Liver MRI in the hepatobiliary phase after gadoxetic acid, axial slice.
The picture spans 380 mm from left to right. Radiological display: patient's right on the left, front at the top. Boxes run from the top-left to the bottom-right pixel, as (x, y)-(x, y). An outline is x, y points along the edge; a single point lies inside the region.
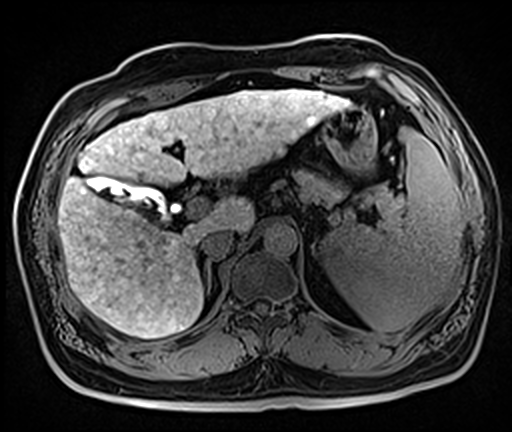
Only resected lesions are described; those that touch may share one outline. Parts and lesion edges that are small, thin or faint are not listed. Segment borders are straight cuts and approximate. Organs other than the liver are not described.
Segment I occupies (200, 198)-(253, 233). Segment III: (164, 90)-(349, 175). Segment IV is seen at (80, 112)-(185, 183). Segment V occupies outline (70, 178) (77, 178) (94, 196) (124, 210) (135, 212) (158, 230) (183, 234) (188, 226) (199, 226) (203, 235) (191, 246) (191, 251) (68, 269) (58, 225) (58, 212) (64, 186). Segment VI: (68, 252)-(203, 337).
No resected lesion lies on this slice.